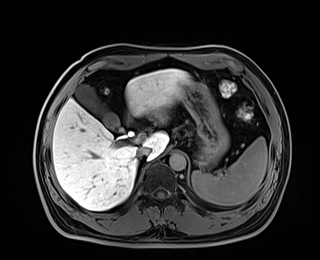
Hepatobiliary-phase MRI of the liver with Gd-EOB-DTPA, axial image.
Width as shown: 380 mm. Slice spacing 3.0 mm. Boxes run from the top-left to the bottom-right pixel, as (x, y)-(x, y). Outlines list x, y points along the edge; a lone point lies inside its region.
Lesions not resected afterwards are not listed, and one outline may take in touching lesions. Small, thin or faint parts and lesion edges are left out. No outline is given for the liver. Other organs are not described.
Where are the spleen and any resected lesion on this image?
The spleen lies at outline (259, 138) (263, 140) (265, 146) (264, 171) (255, 189) (244, 200) (233, 203) (220, 203) (207, 200) (197, 192) (192, 182) (192, 175) (194, 172) (200, 172) (211, 179) (223, 178) (228, 171) (238, 162).